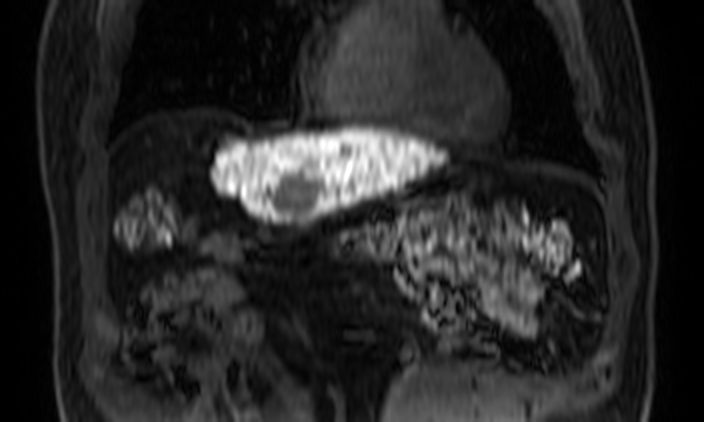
Hepatobiliary-phase MRI of the liver with Gd-EOB-DTPA, coronal reformat.
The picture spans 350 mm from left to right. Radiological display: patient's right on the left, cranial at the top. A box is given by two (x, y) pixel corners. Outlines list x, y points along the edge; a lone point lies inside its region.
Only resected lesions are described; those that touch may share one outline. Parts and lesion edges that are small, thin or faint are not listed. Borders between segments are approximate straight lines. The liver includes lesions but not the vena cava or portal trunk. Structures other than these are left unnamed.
Liver: outline (344, 125) (373, 125) (375, 129) (409, 133) (421, 141) (431, 141) (431, 147) (443, 153) (443, 159) (380, 196) (367, 196) (310, 220) (263, 220) (246, 207) (236, 192) (221, 192) (212, 179) (216, 153) (232, 141) (258, 145) (260, 141) (294, 137) (296, 133) (334, 133). The focal liver lesion lies at outline (288, 173) (309, 173) (307, 178) (309, 181) (315, 177) (325, 178) (325, 183) (317, 190) (321, 195) (317, 198) (315, 211) (307, 214) (308, 220) (276, 219) (280, 214) (274, 207) (272, 198) (276, 195) (280, 182), located in segment III, longest diameter 32 mm here, darker than the surrounding parenchyma.